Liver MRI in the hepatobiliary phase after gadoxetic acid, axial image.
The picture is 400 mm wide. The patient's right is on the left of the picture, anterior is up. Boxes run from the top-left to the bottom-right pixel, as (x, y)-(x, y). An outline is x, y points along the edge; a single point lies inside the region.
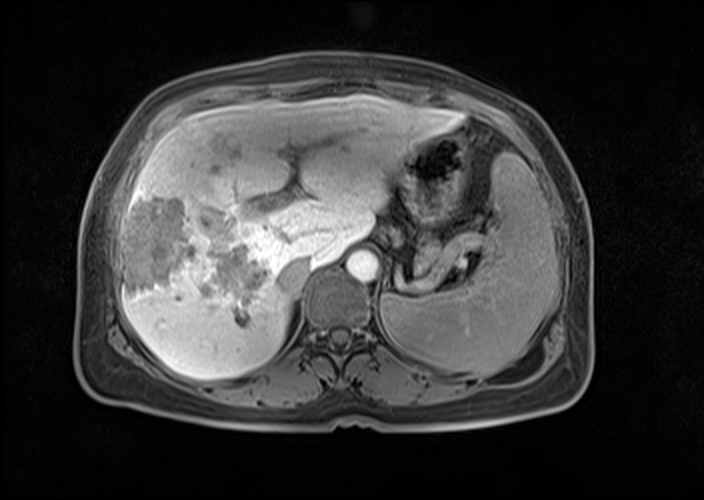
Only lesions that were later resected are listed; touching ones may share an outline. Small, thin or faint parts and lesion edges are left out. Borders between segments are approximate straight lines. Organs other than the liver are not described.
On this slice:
- Couinaud segment I: outline (314, 198) (375, 214) (375, 225) (369, 235) (354, 241) (337, 259) (310, 273) (311, 257) (288, 259) (288, 240) (278, 223) (278, 212) (298, 200)
- Couinaud segment II: outline (350, 92) (373, 92) (428, 106) (453, 108) (465, 114) (463, 125) (428, 137) (391, 172) (387, 182) (389, 201) (375, 213) (318, 197) (304, 177) (308, 158) (316, 150) (325, 148) (326, 140) (323, 137) (310, 139) (302, 102)
- Couinaud segment IV: outline (262, 98) (301, 102) (309, 139) (290, 143) (285, 148) (289, 160) (287, 179) (258, 197) (178, 126) (196, 112)
- Couinaud segment VII: outline (278, 276) (277, 285) (291, 304) (283, 339) (269, 359) (233, 377) (198, 379) (174, 369) (144, 343) (120, 307) (120, 292) (124, 290)
- Couinaud segment VIII: outline (176, 126) (198, 148) (241, 180) (273, 214) (287, 240) (287, 261) (277, 277) (120, 291) (118, 228) (126, 202) (138, 172) (156, 142)
- Focal liver lesion 1: outline (144, 196) (175, 196) (183, 202) (189, 218) (193, 253) (187, 261) (178, 263) (171, 270) (165, 283) (154, 283) (141, 295) (132, 297) (122, 287) (126, 271) (124, 246) (132, 210) and outline (212, 136) (225, 136) (237, 148) (239, 157) (233, 163) (224, 163) (208, 145) (208, 140); located in Couinaud segment VIII; measuring 62 mm on this slice (largest piece); darker than the surrounding parenchyma
- Focal liver lesion 2: outline (248, 244) (255, 244) (257, 255) (267, 268) (267, 275) (261, 285) (253, 290) (251, 301) (242, 303) (233, 295) (220, 293) (210, 287) (208, 272) (216, 267) (218, 260) (230, 248) (245, 248); located in Couinaud segment VIII, partly also Couinaud segment VII; longest diameter 35 mm here